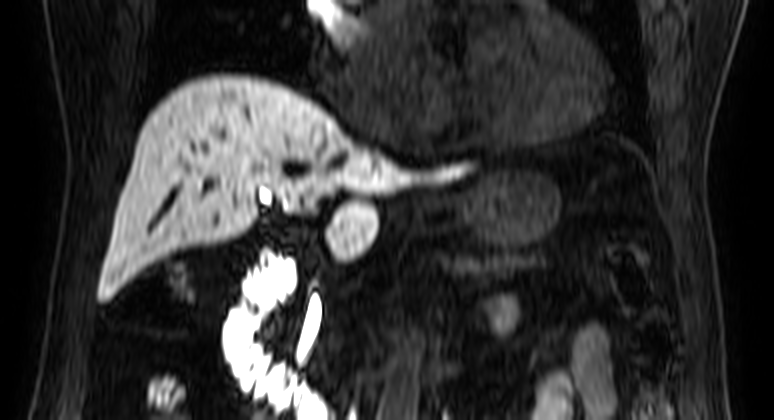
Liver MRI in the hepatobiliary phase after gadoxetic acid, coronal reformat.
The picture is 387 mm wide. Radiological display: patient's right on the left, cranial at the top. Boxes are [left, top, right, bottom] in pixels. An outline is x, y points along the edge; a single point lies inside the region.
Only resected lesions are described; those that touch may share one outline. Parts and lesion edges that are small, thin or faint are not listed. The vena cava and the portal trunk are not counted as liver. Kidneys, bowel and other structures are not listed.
{"liver": "outline 211,72 272,76 297,100 312,100 322,108 351,144 422,168 425,174 365,201 379,226 358,255 339,255 330,238 338,213 358,195 329,191 311,207 308,199 259,191 255,222 240,235 220,243 175,247 170,255 149,259 108,299 101,299 100,277 142,125 181,84"}